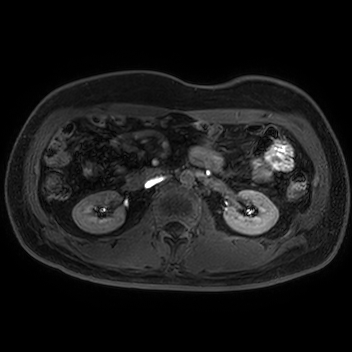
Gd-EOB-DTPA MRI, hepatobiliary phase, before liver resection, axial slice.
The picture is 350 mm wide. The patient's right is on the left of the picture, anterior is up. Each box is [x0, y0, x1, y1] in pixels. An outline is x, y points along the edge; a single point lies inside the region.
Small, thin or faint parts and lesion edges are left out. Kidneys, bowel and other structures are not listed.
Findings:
- Right paraspinal musculature: outline 149,232 151,232 151,238 163,241 169,247 167,260 164,260 159,267 111,266 97,262 82,251 83,246 89,243 114,246 127,241 137,242
- Left paraspinal musculature: outline 201,235 221,240 231,237 257,240 263,245 264,252 259,260 249,266 217,270 193,269 183,263 180,250 184,244 192,243